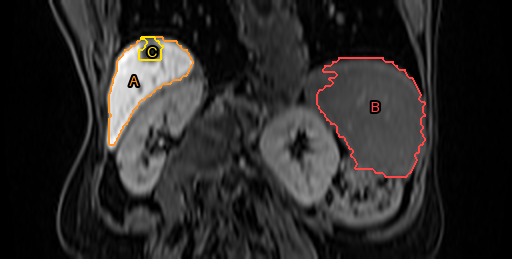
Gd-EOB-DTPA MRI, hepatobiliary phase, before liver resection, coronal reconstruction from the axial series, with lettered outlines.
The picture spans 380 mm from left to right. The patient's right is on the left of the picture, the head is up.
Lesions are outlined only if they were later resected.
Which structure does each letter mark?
A: liver
B: spleen
C: focal liver lesion (later resected)